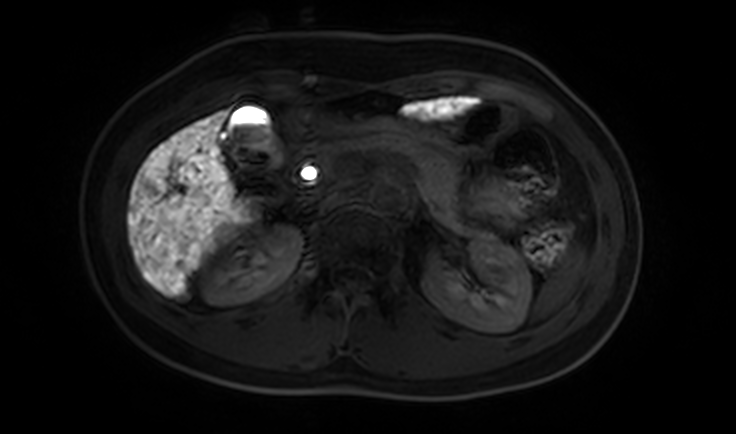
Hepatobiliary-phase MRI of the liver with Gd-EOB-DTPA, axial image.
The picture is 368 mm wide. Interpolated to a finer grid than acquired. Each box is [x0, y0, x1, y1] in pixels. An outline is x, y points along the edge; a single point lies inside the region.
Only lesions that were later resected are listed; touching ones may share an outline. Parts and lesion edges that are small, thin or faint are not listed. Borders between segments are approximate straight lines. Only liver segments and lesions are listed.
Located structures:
- Couinaud segment III: outline 430,98 441,98 442,100 469,98 481,103 463,113 450,115 437,121 422,121 411,111 402,107 410,102
- Couinaud segment V: outline 228,108 221,126 221,153 237,188 237,205 232,205 231,213 225,216 227,223 223,229 128,239 126,208 132,182 148,154 176,132 185,132 196,118
- Couinaud segment VI: outline 202,232 219,233 191,270 179,299 166,299 142,281 128,240
No lesion that was later resected is cut by this slice.